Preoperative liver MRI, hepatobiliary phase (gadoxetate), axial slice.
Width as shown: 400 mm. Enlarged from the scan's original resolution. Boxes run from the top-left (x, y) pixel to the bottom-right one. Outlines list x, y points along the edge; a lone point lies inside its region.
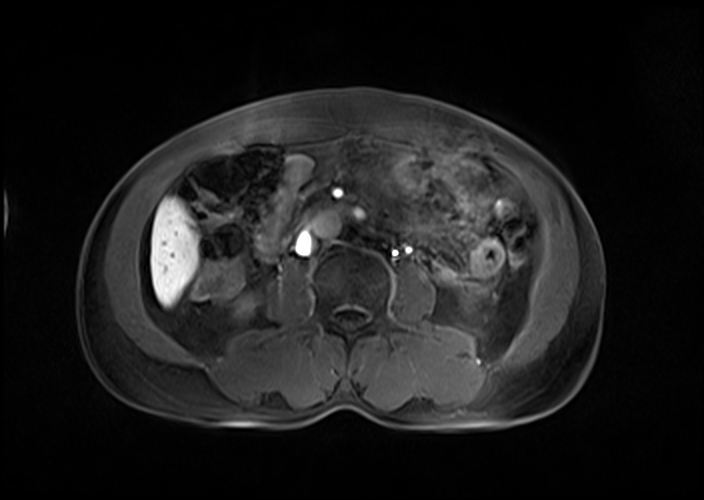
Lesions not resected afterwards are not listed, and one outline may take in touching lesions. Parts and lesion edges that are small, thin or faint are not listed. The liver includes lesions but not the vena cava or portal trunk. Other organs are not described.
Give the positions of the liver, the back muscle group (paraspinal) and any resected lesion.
Liver: (152, 196) to (197, 307). The right back muscle group (paraspinal) is seen at (210, 332) to (341, 407). Left back muscle group (paraspinal): (348, 336) to (481, 409).
This slice passes through no resected lesion.